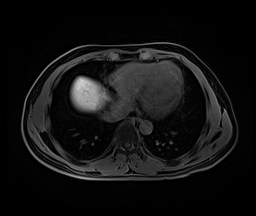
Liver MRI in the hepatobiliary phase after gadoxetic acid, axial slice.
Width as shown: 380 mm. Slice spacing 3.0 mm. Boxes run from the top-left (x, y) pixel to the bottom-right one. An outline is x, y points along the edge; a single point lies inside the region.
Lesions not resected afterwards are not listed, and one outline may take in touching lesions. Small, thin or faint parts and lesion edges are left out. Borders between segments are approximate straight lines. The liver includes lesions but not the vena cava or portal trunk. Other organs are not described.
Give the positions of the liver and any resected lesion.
Liver: outline 82,76 94,81 94,82 98,84 105,92 106,101 103,106 96,111 80,109 74,105 71,100 71,86 76,78.
No resected lesion lies on this slice.